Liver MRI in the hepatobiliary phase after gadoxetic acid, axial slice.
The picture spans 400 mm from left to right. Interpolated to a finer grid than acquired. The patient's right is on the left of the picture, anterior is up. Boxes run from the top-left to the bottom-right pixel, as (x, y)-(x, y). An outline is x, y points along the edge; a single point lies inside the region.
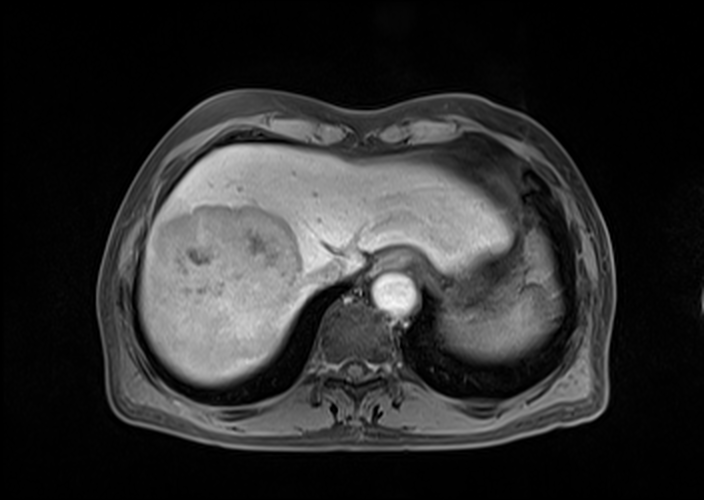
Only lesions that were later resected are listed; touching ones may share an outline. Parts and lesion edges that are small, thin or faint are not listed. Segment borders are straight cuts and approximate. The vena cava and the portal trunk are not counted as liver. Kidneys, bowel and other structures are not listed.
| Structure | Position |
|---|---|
| liver | outline (230, 146) (285, 146) (356, 166) (433, 168) (477, 192) (509, 226) (513, 241) (503, 251) (482, 251) (455, 269) (442, 269) (413, 243) (390, 243) (360, 251) (363, 263) (346, 271) (344, 252) (330, 249) (331, 257) (311, 274) (313, 289) (269, 359) (227, 381) (192, 381) (156, 351) (146, 333) (140, 307) (146, 246) (180, 182) (202, 160) |
| spleen | outline (514, 306) (527, 306) (533, 312) (533, 331) (519, 345) (506, 347) (505, 351) (480, 351) (479, 347) (466, 345) (466, 328) (482, 320) (493, 320) (494, 316) (509, 312) |
| hepatic lesion | outline (198, 204) (257, 206) (281, 216) (293, 230) (291, 233) (299, 250) (303, 272) (303, 299) (297, 306) (291, 329) (275, 353) (243, 375) (219, 383) (192, 381) (176, 371) (146, 333) (140, 307) (146, 246) (160, 224) (191, 212); lying in segment VIII with extension into segment VII; longest diameter 106 mm here |